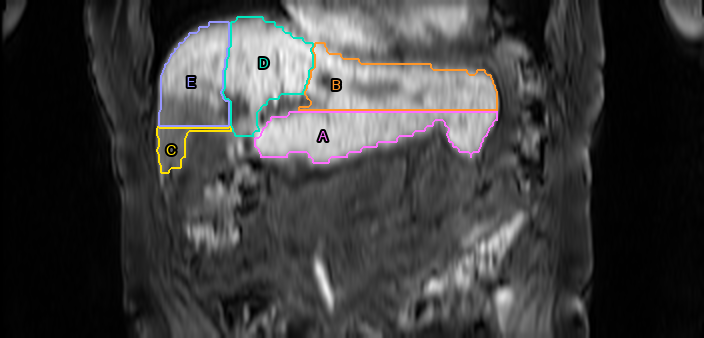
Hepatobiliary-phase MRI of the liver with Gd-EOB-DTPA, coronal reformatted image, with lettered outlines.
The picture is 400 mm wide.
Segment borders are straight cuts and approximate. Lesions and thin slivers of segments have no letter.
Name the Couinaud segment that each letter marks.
A: segment III
B: segment II
C: segment V
D: segment IV
E: segment VIII